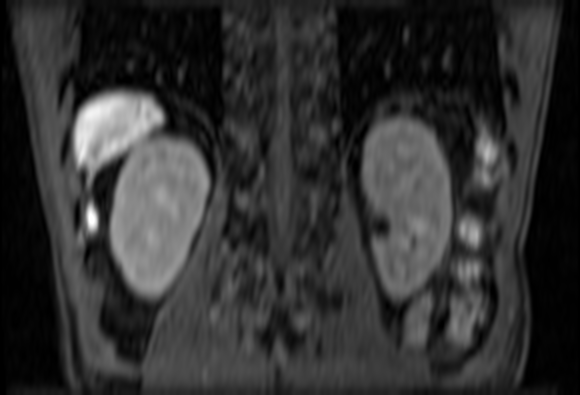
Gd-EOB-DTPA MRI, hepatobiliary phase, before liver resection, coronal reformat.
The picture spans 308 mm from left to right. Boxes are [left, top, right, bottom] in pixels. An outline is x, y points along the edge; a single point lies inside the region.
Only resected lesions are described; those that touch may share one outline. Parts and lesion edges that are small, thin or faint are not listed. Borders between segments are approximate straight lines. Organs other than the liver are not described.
Segment VII: [74, 92, 161, 164].
No resected lesion lies on this slice.